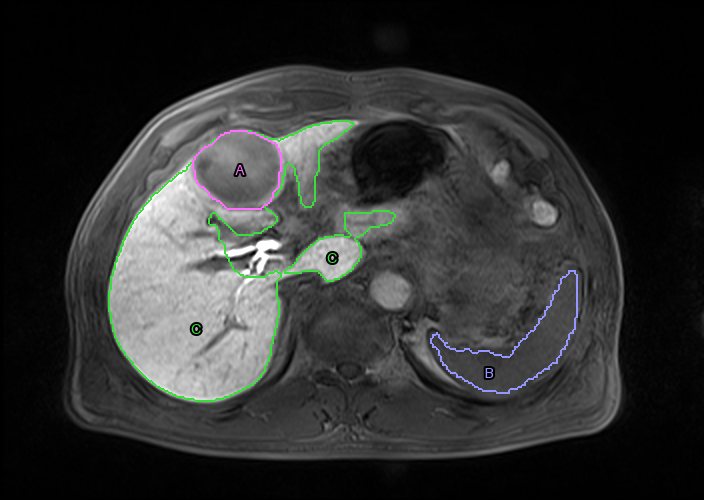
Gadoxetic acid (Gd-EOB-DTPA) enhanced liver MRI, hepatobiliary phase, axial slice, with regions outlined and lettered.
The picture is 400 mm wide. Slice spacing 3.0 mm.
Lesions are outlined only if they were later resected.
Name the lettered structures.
A: lesion (later resected)
B: spleen
C: liver